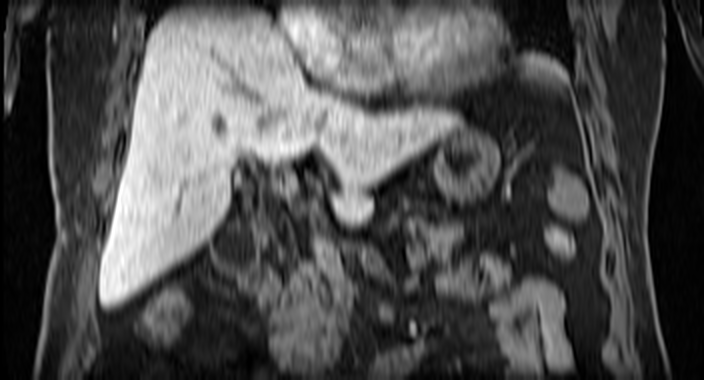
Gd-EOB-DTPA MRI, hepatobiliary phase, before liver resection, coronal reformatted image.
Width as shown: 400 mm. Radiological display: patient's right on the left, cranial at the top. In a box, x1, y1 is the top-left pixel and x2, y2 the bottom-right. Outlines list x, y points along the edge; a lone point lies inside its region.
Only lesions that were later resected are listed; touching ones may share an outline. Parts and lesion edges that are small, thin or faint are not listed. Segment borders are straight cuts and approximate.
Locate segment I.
Outline 337,190 365,190 371,196 373,209 364,226 343,226 336,220 332,196.
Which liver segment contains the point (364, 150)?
Segment II.
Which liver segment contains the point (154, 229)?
Segment V.
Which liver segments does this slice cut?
Segments I, II, IV, V and VIII.
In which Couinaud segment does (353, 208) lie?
Segment I.